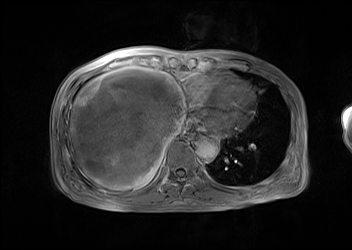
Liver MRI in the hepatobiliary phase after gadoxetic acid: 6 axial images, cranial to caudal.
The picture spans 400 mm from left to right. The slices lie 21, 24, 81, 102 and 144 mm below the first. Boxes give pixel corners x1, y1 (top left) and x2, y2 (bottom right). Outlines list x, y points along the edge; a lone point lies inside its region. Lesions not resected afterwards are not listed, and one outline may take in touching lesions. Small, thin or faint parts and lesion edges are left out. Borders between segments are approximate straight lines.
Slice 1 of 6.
Shows segments IV, VII and VIII. Lesion at x1=74 y1=70 x2=183 y2=185, in segment VIII with extension into segments VII and IV, measuring 142 mm on this slice, hypointense relative to the liver.
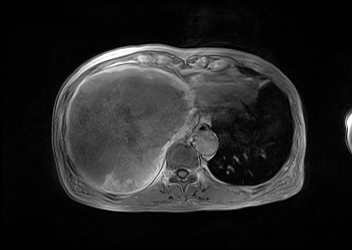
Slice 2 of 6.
Shows segments IV, VII and VIII. Lesion at x1=67 y1=68 x2=189 y2=191, located in segment VIII, partly also segments VII and IV, 153 mm across on this slice, hypointense to the surrounding liver.
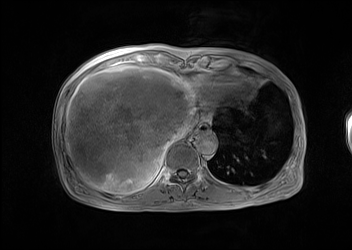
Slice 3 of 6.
Shows segments IV, VII and VIII. Lesion at x1=70 y1=67 x2=188 y2=190, located in segment VIII, extending into segments VII and IV, 151 mm across on this slice, darker than the surrounding parenchyma.
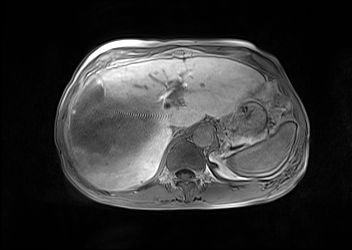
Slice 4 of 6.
Shows segments I, II, IV, VII and VIII. Lesion at x1=68 y1=76 x2=158 y2=176, in segment VIII, partly also segment VII, measuring 115 mm on this slice, hypointense to the surrounding liver.
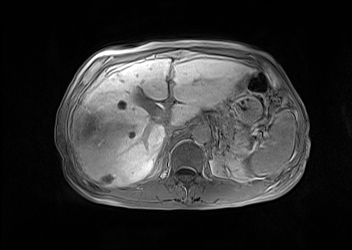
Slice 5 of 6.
Shows segments I, III, IV, V and VI. Lesion at x1=74 y1=105 x2=128 y2=153, in segment V, partly also segment VI, 64 mm across on this slice, hypointense relative to the liver.
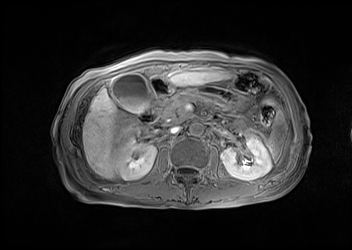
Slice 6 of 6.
Shows segments III, V and VI.
Overall: lesion in segment VIII with extension into segment VII, up to 154 mm across; later resected.